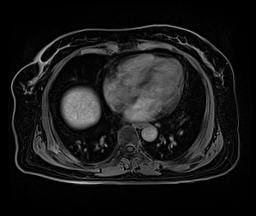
Liver MRI in the hepatobiliary phase after gadoxetic acid: 6 axial images, cranial to caudal.
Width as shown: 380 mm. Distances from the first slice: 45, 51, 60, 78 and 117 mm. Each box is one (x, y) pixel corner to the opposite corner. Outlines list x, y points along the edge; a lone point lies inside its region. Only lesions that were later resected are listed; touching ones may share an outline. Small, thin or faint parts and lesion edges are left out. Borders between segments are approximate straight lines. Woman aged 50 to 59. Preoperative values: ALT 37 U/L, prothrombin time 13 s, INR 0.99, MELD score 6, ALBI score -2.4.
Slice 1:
Seen here: segments 4 and 8.
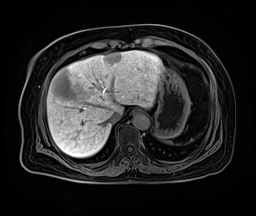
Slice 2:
Seen here: segments 1, 2, 4, 7 and 8. Hepatic lesion at (104, 52) to (121, 63), located in segment 2, longest diameter 28 mm here, darker than the surrounding parenchyma.
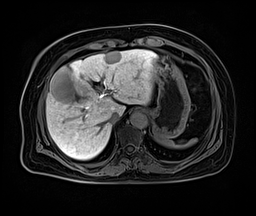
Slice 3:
Seen here: segments 1, 3, 4, 7 and 8. Hepatic lesion at (104, 51) to (121, 63), located in segment 3, 28 mm across on this slice, hypointense to the surrounding liver.
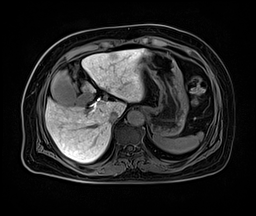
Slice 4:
Seen here: segments 1, 3, 4, 5 and 6. Hepatic lesion at (109, 53) to (118, 60), in segment 3, longest diameter 15 mm here, hypointense relative to the liver.
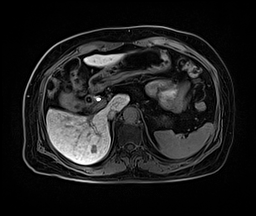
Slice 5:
Seen here: segments 1, 3, 5 and 6.
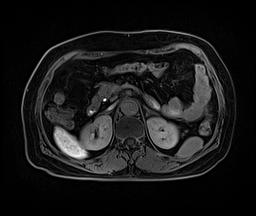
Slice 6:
Seen here: the liver.
Impression: hepatic lesion in segments 2 and 3, up to 29 mm across; later resected. Pathology result on record: liver fibrosis. Pathology of the surrounding liver: fibrosis or cirrhosis.
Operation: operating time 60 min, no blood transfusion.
Outcome: no grade B/C post-hepatectomy liver failure.